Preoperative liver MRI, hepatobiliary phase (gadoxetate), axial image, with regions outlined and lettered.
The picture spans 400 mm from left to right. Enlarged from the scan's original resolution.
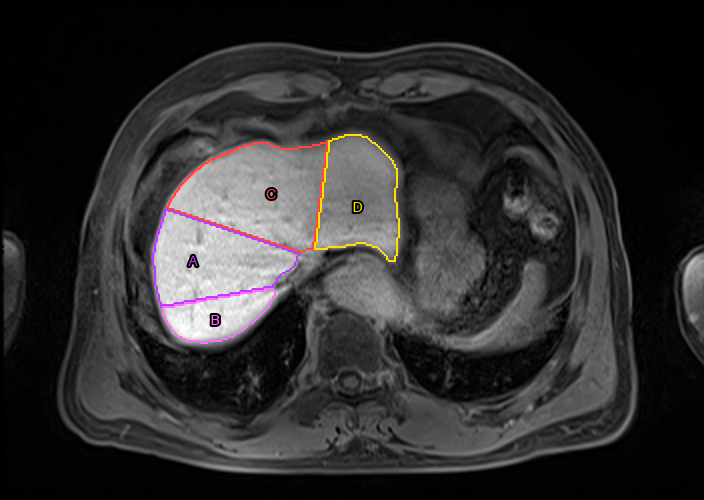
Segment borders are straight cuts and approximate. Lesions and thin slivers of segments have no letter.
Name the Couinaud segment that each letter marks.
A: segment VIII (right anterior section, superior)
B: segment VII (right posterior section, superior)
C: segment IV (left medial section)
D: segment II (left lateral section, superior)